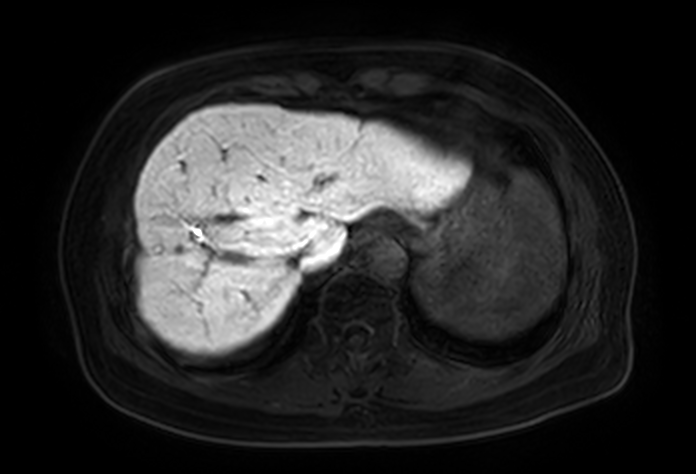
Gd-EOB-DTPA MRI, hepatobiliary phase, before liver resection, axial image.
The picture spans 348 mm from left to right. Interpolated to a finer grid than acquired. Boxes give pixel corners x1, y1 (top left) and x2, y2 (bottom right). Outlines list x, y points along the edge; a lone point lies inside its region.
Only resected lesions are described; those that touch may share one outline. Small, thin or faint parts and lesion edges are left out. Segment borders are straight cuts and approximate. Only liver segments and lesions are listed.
Segment I (caudate lobe): x1=294 y1=216 x2=347 y2=273. Segment II (left lateral section, superior) is seen at x1=306 y1=114 x2=469 y2=223. Segment IV (left medial section) lies at outline 220,106 275,106 307,114 307,215 293,225 140,185 152,156 184,120. Segment VII (right posterior section, superior) lies at x1=138 y1=254 x2=297 y2=353. Segment VIII (right anterior section, superior) is seen at outline 138,186 279,220 293,226 299,247 289,255 146,255 136,215.
This slice passes through no resected lesion.